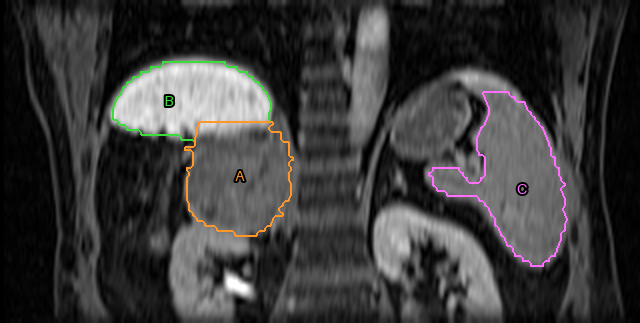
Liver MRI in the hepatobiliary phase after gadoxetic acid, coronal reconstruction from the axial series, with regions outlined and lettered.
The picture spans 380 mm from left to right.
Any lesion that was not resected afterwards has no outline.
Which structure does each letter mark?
A: hepatic lesion (later resected)
B: liver
C: spleen